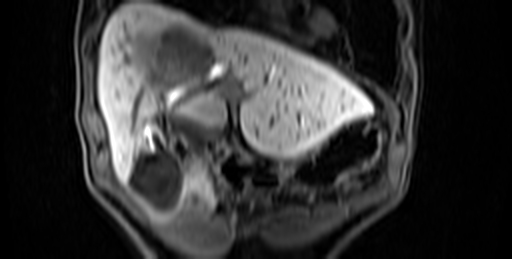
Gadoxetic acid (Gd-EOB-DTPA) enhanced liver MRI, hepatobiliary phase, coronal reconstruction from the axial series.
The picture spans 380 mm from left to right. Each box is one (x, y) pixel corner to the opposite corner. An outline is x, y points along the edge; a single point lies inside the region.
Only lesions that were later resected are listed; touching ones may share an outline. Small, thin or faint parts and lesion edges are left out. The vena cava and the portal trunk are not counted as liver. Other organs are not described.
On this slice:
- Liver: (96, 0) to (373, 181)
- Liver lesion: (128, 32) to (215, 80); 67 mm across on this slice; hypointense relative to the liver